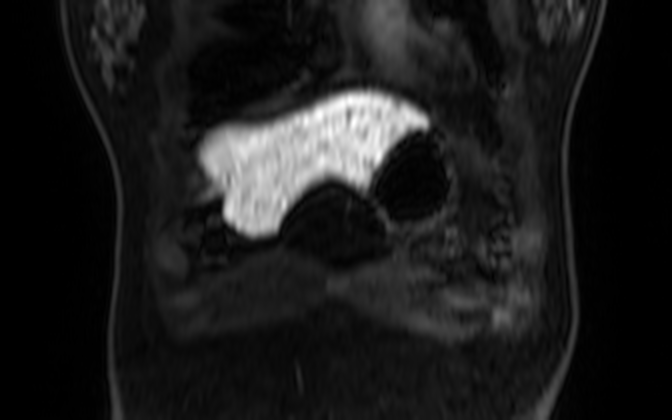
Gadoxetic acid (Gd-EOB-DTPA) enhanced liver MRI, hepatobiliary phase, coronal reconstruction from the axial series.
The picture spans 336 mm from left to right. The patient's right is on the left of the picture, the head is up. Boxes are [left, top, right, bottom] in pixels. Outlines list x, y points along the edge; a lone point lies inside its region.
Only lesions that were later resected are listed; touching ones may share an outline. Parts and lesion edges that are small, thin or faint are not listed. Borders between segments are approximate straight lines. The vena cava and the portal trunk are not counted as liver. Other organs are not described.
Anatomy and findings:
- Liver: outline 345,92 390,92 400,96 429,117 427,130 409,127 404,135 399,135 360,187 338,175 327,175 311,183 289,205 274,231 264,235 239,231 226,218 224,181 215,179 202,162 208,141 229,128 258,132